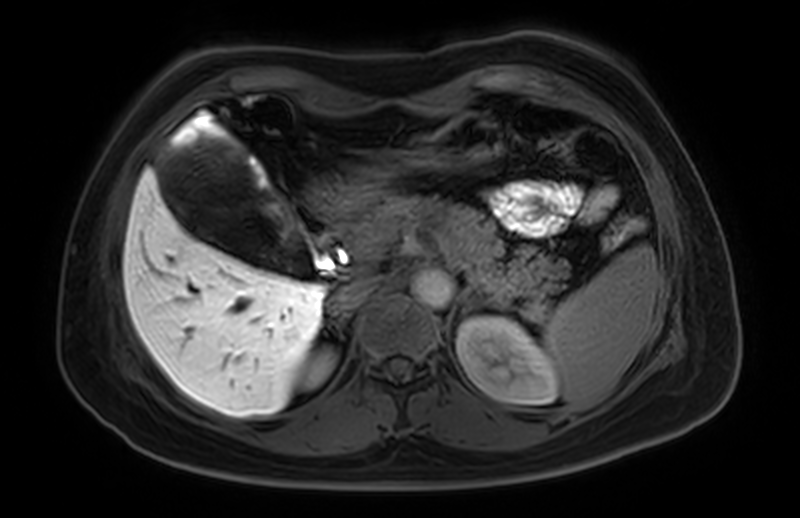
Liver MRI in the hepatobiliary phase after gadoxetic acid, axial image.
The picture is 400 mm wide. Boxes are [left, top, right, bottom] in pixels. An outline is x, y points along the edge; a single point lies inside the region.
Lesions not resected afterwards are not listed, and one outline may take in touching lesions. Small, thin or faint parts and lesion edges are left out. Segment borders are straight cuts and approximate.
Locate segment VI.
Outline 206,296 248,300 321,298 317,329 295,368 287,401 279,409 230,415 186,393 150,353 128,307 128,300 187,300.
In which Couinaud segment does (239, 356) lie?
Segment VI.
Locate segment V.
Outline 146,170 155,176 165,209 192,240 262,274 317,286 321,297 248,299 206,295 187,299 126,299 126,230 136,186.
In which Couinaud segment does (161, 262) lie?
Segment V.
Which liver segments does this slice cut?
Segments V and VI.